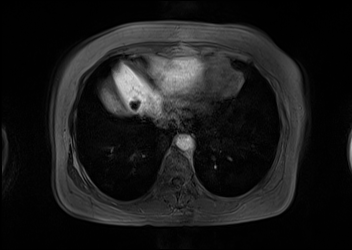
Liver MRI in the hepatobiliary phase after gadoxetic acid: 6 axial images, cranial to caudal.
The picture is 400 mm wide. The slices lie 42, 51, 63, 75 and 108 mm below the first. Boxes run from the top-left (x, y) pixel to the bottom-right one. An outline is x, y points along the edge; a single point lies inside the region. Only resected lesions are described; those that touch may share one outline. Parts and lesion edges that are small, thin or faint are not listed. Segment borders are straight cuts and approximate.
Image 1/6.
Seen here: segments II, IV and VIII.
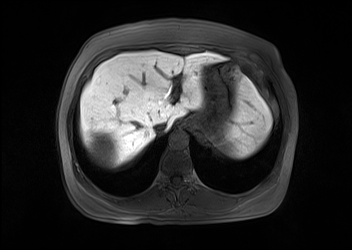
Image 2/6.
Seen here: segments I, III, IV, VII and VIII. Liver lesion at (87, 131) to (116, 167), lying in segment VII, longest diameter 45 mm here, hypointense to the surrounding liver.
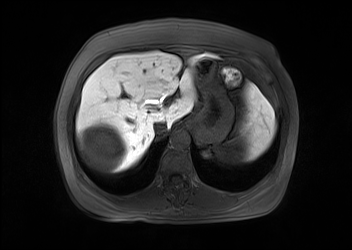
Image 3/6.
Seen here: segments I, III, IV, VII and VIII. Liver lesion at (77, 123) to (126, 172), located in segment VII, 61 mm across on this slice, hypointense relative to the liver.
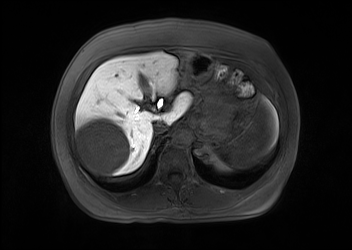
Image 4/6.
Seen here: segments I, III, IV, V and VI. Liver lesion at (75, 117) to (129, 175), lying in segment VI, 69 mm across on this slice, hypointense relative to the liver.
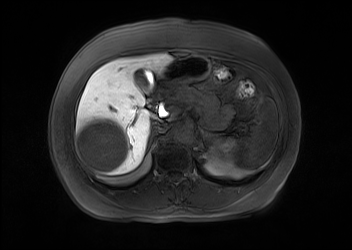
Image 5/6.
Seen here: segments IV, V and VI. Liver lesion at (77, 119) to (127, 171), lying in segment VI, 64 mm across on this slice, hypointense relative to the liver.
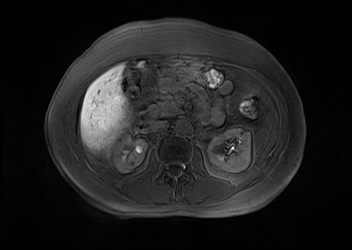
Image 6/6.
Seen here: segments V and VI.
Overall: liver lesion in segment VI with extension into segment VII, up to 69 mm across; later resected. Histology of the resected specimen: hepatocellular carcinoma. Pathology of the surrounding liver: fibrosis or cirrhosis.